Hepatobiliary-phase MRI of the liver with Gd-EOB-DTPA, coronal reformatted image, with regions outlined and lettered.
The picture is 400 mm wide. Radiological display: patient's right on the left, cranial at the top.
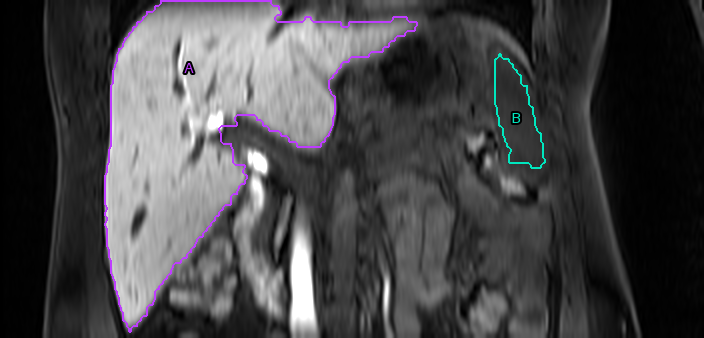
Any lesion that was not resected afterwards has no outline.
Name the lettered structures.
A: liver
B: spleen